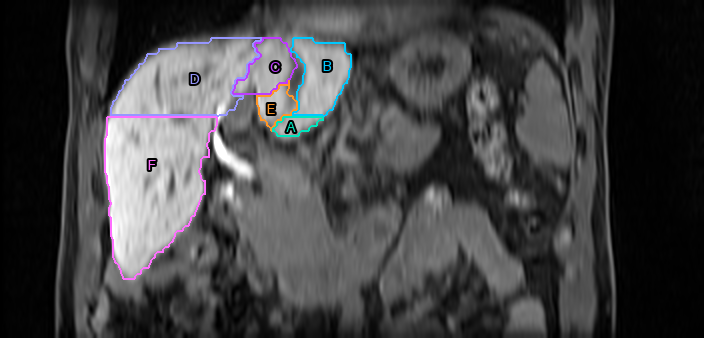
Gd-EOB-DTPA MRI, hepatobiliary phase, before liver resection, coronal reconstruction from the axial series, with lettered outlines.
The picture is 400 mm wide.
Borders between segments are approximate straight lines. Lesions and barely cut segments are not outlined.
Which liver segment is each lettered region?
A: S3
B: S2
C: S4
D: S8
E: S1
F: S5